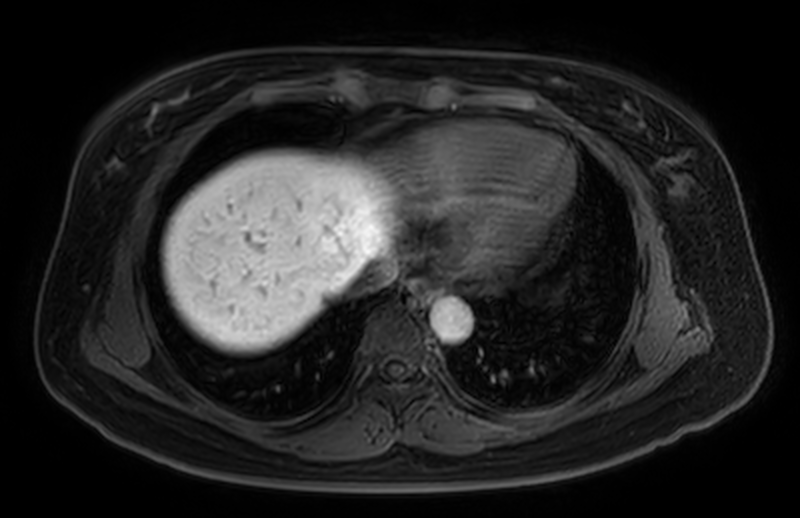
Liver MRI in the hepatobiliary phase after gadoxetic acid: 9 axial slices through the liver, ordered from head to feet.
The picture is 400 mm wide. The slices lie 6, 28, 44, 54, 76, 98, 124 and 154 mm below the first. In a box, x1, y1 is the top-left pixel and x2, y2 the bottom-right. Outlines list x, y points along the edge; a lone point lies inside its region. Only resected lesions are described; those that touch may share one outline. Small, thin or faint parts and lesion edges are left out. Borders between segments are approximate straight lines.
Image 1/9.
Shows Couinaud segments II, IV, VII and VIII.
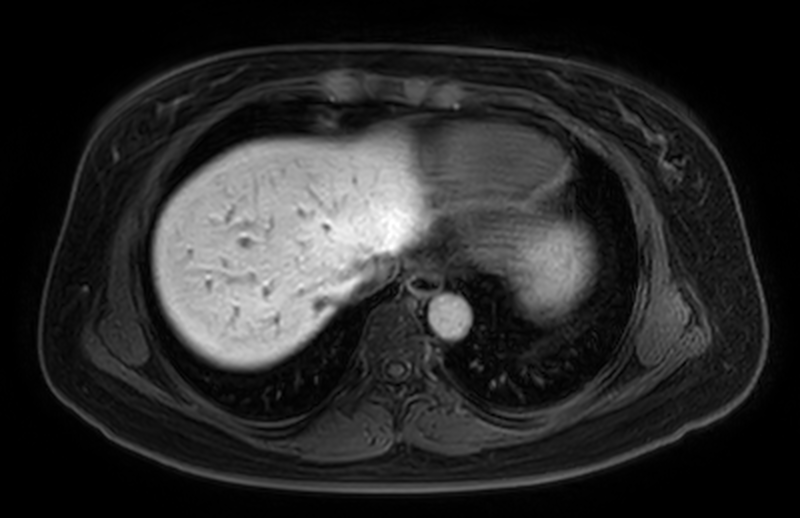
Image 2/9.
Shows Couinaud segments II, IV, VII and VIII.
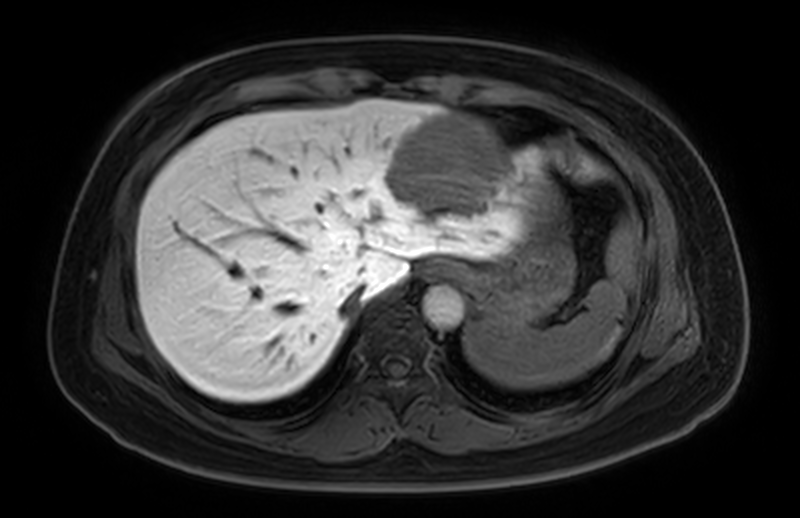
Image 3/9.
Shows Couinaud segments I, II, IV, VII and VIII. Focal liver lesion at x1=386 y1=114 x2=521 y2=223, lying in Couinaud segment II, measuring 68 mm on this slice, darker than the surrounding parenchyma.
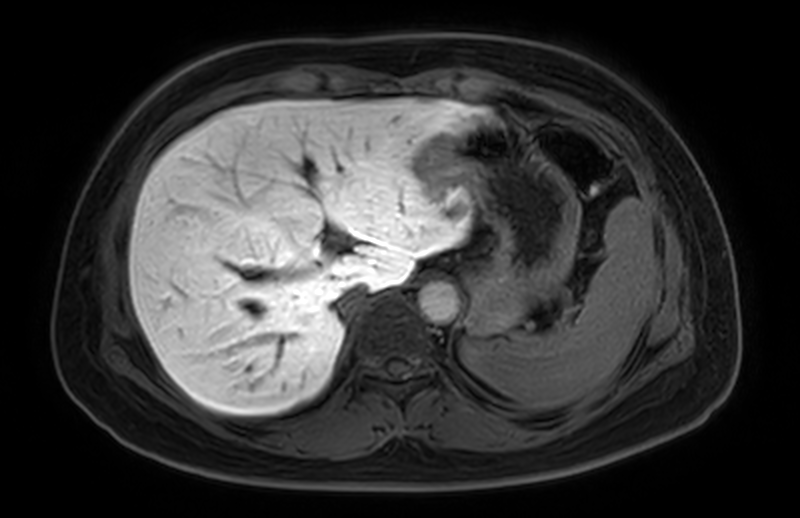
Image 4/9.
Shows Couinaud segments I, III, IV, VII and VIII. Focal liver lesion at x1=414 y1=132 x2=471 y2=221, in Couinaud segment III, 46 mm across on this slice, hypointense relative to the liver.
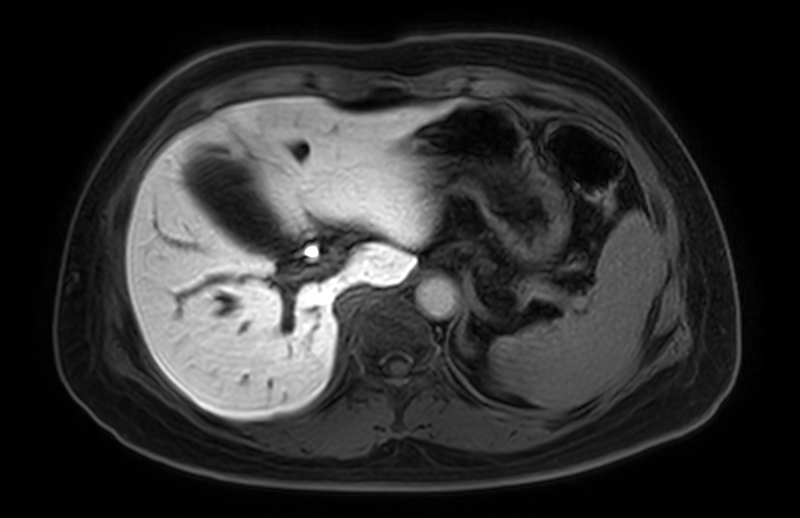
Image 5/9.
Shows Couinaud segments I, III, IV, V and VI.
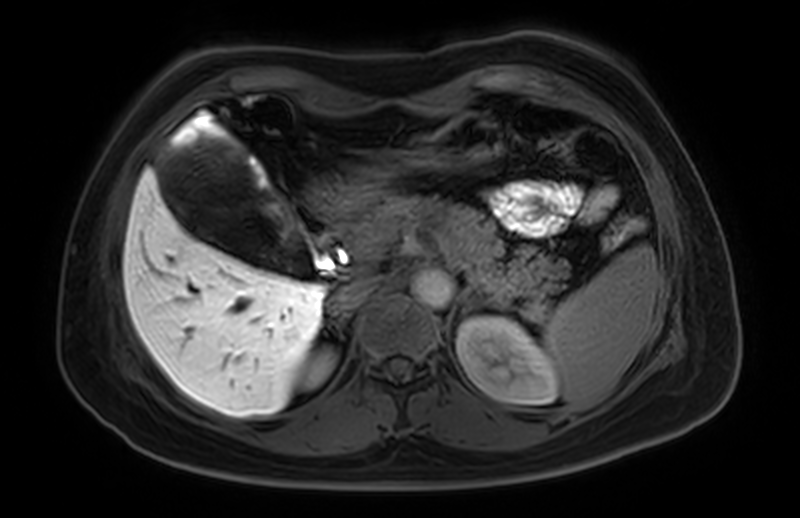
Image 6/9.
Shows Couinaud segments V and VI.
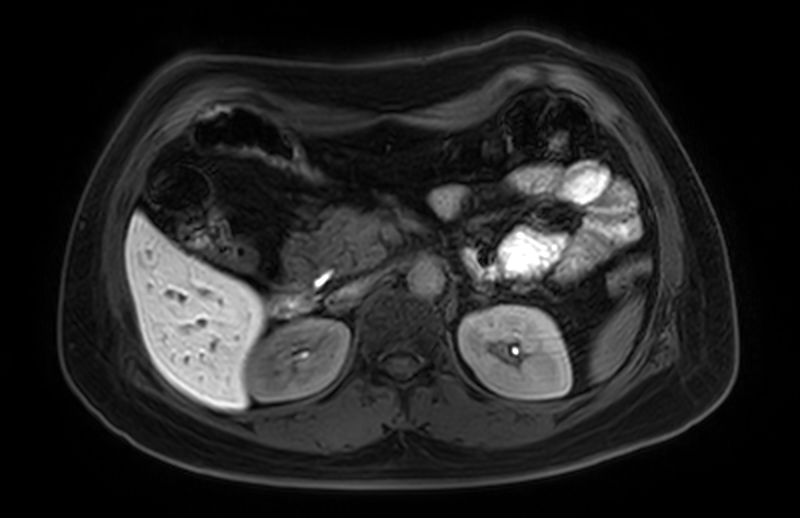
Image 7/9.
Shows Couinaud segments V and VI.
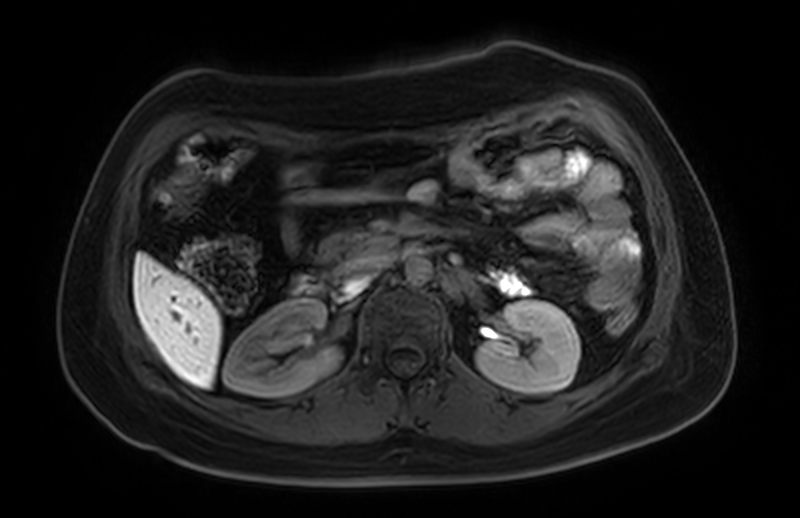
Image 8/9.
Shows the liver.
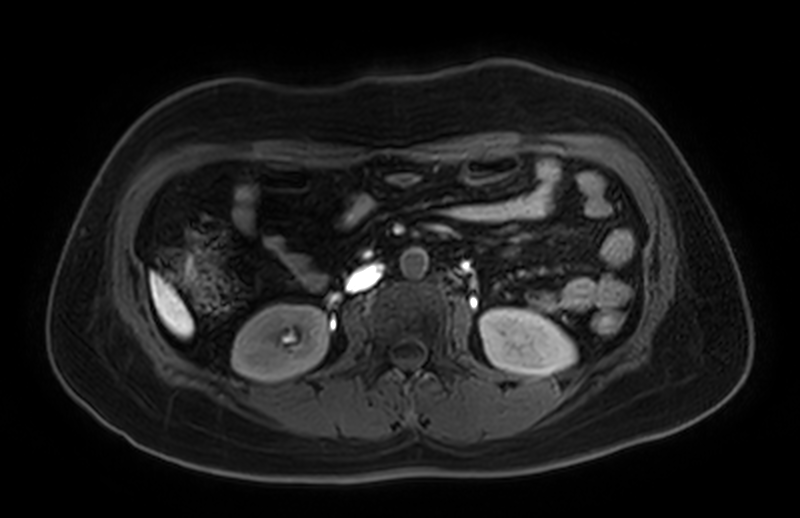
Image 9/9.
Shows the liver.
Overall: focal liver lesion in Couinaud segment II, partly also Couinaud segment III, up to 70 mm across; later resected. Pathology result on record: hepatocellular adenoma.